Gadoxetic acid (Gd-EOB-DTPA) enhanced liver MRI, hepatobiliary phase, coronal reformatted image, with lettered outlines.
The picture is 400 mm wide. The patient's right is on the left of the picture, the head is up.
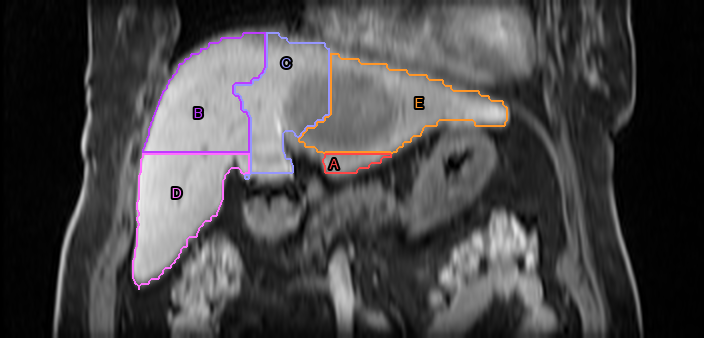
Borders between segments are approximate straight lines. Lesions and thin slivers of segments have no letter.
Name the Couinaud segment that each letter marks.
A: segment III
B: segment VIII
C: segment IV
D: segment V
E: segment II